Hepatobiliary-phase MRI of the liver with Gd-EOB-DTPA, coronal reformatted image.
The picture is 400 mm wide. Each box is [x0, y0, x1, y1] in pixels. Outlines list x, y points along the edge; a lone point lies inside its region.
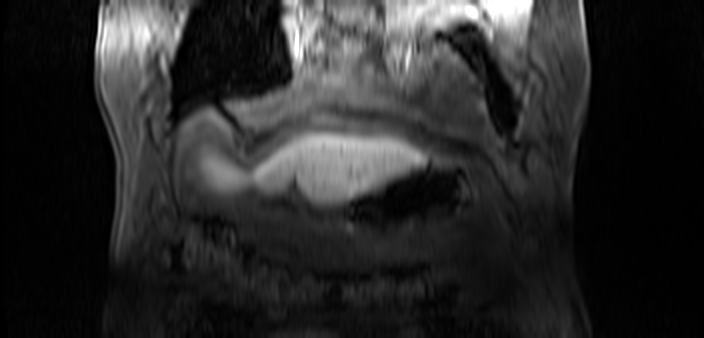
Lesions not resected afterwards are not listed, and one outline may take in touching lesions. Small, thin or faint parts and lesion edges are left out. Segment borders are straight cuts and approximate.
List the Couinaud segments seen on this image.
Couinaud segments III and IV.
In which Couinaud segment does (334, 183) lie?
Couinaud segment III.
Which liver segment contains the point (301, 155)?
Couinaud segment IV.